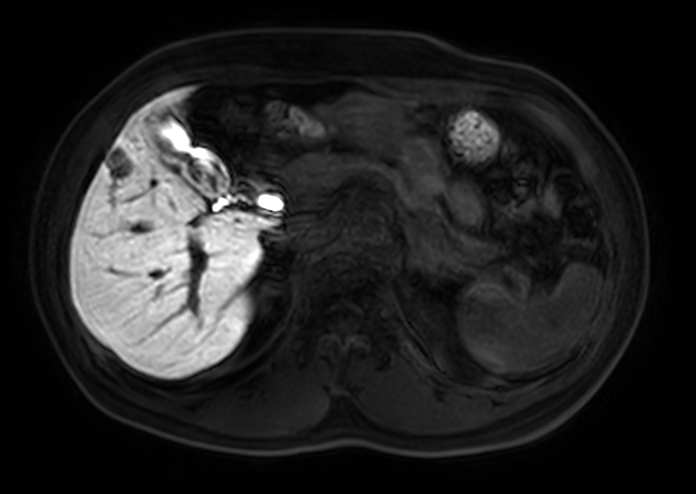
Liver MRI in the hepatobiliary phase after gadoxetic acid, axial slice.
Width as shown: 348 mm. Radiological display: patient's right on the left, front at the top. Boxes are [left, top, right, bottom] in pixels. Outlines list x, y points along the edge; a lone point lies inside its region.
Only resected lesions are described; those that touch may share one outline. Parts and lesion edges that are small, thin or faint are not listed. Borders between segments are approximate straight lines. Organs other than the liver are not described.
Segment V: outline 160,98 169,105 151,114 143,141 203,202 199,219 185,228 187,263 74,295 72,246 86,192 104,163 108,148 124,133 134,112 and outline 228,212 261,214 269,218 273,225 266,225 255,232 261,238 259,243 219,255 204,253 196,241 200,224 212,216 223,216. Segment VI lies at outline 260,242 265,246 265,255 251,279 241,286 251,304 249,335 239,349 199,371 158,375 128,363 92,331 74,299 76,294 187,264 187,311 195,316 200,311 202,272 212,256. The focal liver lesion is seen at outline 118,140 127,140 135,146 137,167 125,183 114,185 102,179 102,164 108,148, in segment V, measuring 24 mm on this slice.